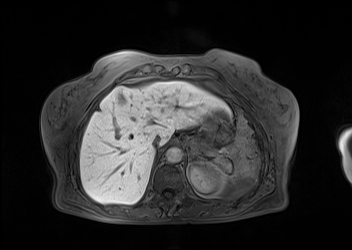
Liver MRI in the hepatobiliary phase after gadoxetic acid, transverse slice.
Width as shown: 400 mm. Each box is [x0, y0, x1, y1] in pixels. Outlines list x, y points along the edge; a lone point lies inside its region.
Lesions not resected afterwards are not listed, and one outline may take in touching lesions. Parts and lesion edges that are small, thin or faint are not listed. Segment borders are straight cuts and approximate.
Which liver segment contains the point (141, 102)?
Couinaud segment IV.
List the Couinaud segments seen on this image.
Couinaud segments I, II, IV, VII and VIII.
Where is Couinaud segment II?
Outline 170,81 187,82 202,90 206,90 223,101 231,110 231,114 224,109 216,109 206,113 198,122 192,124 189,127 175,128 174,130 168,128 167,126 160,123 153,82.
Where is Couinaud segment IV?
Outline 152,82 159,122 151,121 147,124 105,98 117,86 139,88.
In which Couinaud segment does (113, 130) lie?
Couinaud segment VIII.
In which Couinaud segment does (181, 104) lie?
Couinaud segment II.